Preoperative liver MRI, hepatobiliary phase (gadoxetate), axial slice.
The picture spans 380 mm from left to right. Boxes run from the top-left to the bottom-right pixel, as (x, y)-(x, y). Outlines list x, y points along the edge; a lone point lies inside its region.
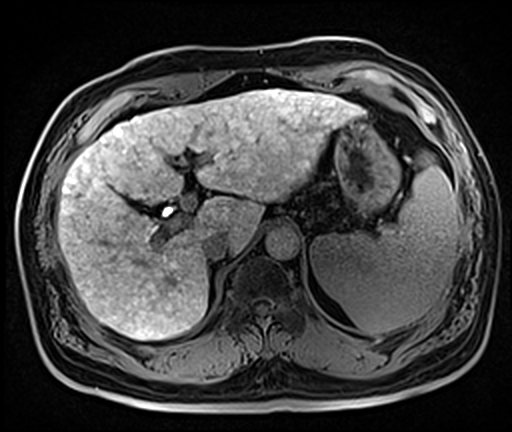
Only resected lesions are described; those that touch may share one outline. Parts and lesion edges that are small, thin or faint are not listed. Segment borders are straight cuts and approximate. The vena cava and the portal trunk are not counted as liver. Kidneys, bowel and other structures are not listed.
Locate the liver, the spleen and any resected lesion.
Liver: outline (256, 90) (325, 94) (355, 104) (363, 111) (327, 130) (303, 179) (281, 197) (257, 202) (263, 206) (261, 217) (253, 235) (239, 251) (230, 247) (230, 238) (225, 231) (216, 231) (203, 238) (201, 251) (207, 276) (207, 307) (199, 321) (161, 339) (136, 339) (100, 321) (82, 299) (58, 237) (62, 188) (78, 156) (114, 126) (136, 116). The spleen is seen at outline (428, 166) (441, 170) (455, 200) (455, 249) (449, 275) (435, 301) (419, 317) (389, 329) (364, 329) (320, 285) (312, 244) (336, 234) (357, 236) (368, 244) (389, 238) (398, 231) (418, 174).
No lesion that was later resected is cut by this slice.